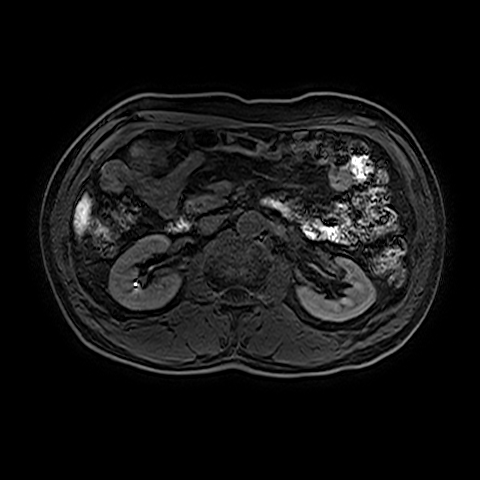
Gd-EOB-DTPA MRI, hepatobiliary phase, before liver resection, axial slice.
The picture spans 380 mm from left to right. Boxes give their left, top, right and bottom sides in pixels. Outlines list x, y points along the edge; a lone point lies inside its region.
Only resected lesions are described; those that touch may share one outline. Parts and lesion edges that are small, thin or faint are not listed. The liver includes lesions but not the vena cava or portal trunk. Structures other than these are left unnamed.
The liver lies at left=75, top=197, right=89, bottom=230. The right paraspinal muscle group lies at left=130, top=311, right=233, bottom=357. The left paraspinal muscle group lies at left=242, top=308, right=340, bottom=361.